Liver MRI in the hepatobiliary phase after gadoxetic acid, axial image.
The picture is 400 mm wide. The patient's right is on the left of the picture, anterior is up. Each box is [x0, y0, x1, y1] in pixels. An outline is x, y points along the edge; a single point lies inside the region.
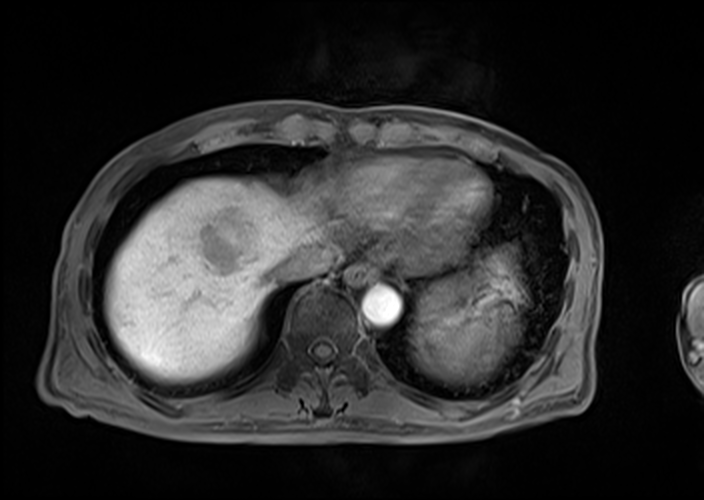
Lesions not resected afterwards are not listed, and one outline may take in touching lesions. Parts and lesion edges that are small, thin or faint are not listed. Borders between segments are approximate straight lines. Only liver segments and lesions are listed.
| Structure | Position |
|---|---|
| segment IV | (239, 212) |
| segment VII | (183, 345) |
| segment VIII | (171, 263) |
| hepatic lesion | [200, 204, 257, 271]; in segments IV and VIII; measuring 40 mm on this slice |